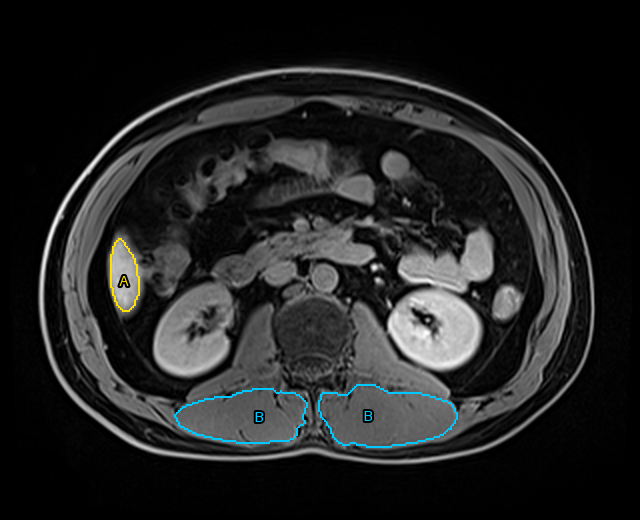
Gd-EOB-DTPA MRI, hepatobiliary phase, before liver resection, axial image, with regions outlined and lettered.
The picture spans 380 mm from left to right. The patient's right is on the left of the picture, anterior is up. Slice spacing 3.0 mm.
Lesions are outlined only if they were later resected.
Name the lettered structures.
A: liver
B: paraspinal muscle group